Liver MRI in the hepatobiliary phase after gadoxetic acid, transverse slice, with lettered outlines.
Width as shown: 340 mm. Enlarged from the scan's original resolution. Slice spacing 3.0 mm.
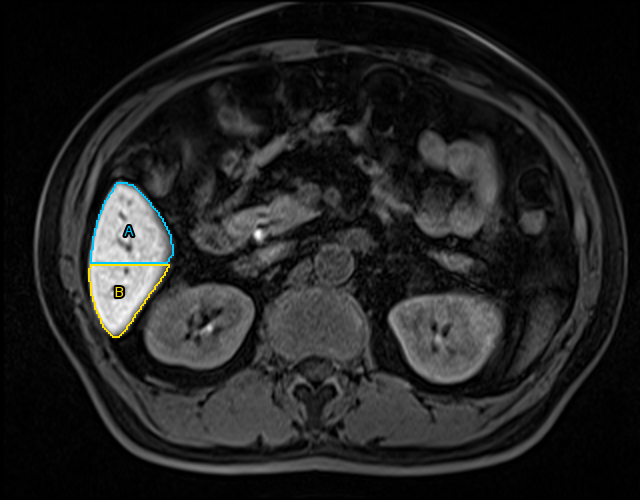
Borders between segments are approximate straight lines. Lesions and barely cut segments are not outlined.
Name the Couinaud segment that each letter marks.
A: segment 5
B: segment 6